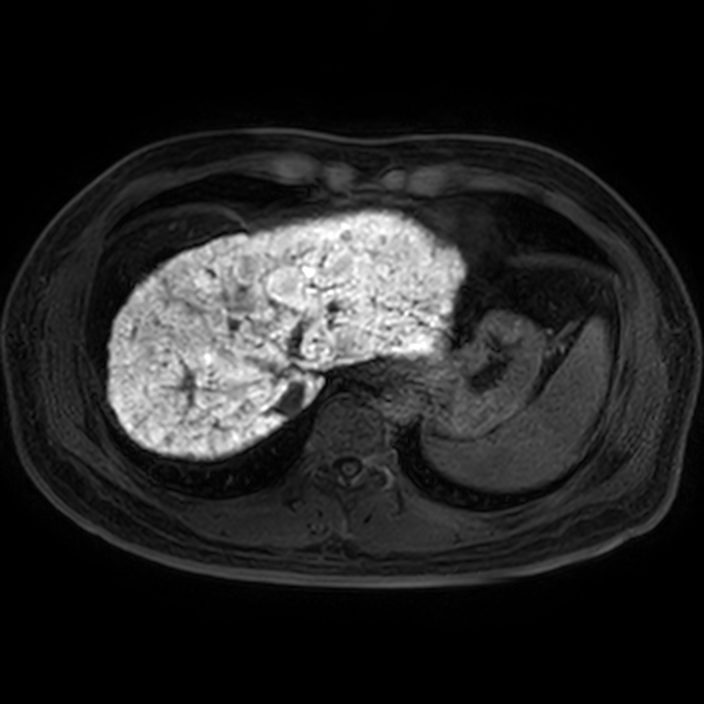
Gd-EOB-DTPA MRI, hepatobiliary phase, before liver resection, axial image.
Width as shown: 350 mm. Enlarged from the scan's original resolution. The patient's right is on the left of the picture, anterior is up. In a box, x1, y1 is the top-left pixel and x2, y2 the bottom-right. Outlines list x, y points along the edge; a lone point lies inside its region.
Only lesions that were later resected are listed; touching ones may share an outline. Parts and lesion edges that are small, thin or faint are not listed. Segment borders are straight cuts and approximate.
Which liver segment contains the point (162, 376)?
Segment 8.
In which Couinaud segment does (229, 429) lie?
Segment 7.
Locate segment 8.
Outline 128,302 255,360 283,374 287,381 140,443 124,427 108,395 108,346 114,322.
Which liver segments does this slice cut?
Segments 1, 2, 4, 7 and 8.